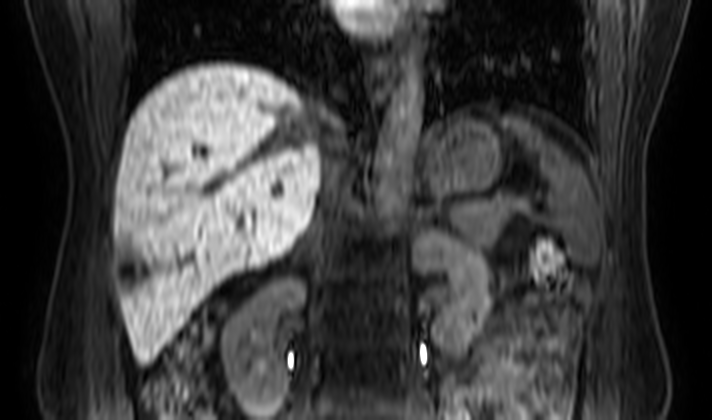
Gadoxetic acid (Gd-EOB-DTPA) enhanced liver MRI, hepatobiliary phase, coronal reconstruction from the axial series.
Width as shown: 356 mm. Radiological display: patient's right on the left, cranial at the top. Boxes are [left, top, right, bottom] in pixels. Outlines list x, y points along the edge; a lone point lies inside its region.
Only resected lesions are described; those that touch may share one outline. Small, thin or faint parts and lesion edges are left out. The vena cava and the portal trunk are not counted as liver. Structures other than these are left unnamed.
The liver occupies [114, 64, 319, 363]. Spleen: outline 505,116 522,116 534,124 543,140 564,148 567,158 583,169 591,194 597,197 601,229 594,263 579,263 556,226 550,206 554,181 544,166 544,149 533,147 508,123 501,123. The liver lesion is seen at [114, 252, 153, 295], 24 mm across on this slice, hypointense relative to the liver.